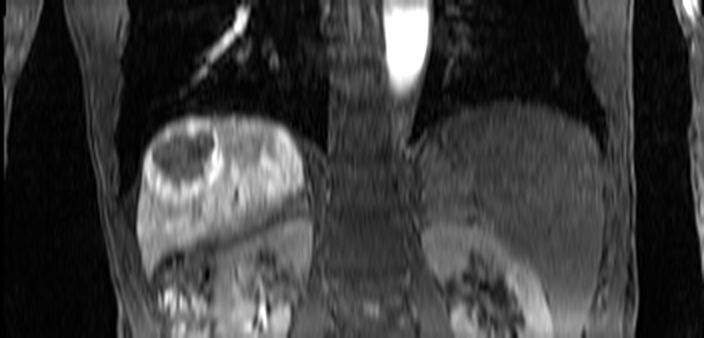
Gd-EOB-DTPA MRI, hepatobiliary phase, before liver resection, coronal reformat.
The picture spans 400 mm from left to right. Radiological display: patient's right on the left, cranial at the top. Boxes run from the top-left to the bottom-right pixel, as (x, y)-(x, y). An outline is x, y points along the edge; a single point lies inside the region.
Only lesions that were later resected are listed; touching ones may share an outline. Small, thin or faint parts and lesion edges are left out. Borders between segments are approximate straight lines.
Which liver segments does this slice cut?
Couinaud segments V, VI, VII and VIII.
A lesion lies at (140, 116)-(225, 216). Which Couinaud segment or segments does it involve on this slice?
Couinaud segments V, VI, VII and VIII.
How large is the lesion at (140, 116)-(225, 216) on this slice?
About 64 mm.
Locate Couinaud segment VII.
Outline (179, 116) (258, 116) (271, 127) (282, 127) (297, 138) (307, 183) (183, 184) (181, 179) (165, 179) (164, 175) (178, 165) (142, 154) (154, 153) (160, 143) (178, 143) (190, 135) (190, 126) (164, 125).
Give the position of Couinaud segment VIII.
Outline (142, 158) (160, 158) (161, 162) (163, 164) (176, 164) (177, 167) (173, 168) (170, 173) (165, 173) (163, 175) (163, 178) (165, 180) (181, 180) (181, 183) (180, 184) (140, 184) (140, 180) (142, 178) and outline (163, 126) (190, 127) (191, 130) (188, 136) (181, 136) (178, 142) (160, 142) (154, 152) (144, 152) (148, 143) (158, 135).
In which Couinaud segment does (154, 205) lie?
Couinaud segment V.
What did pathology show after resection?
Hepatocellular carcinoma.